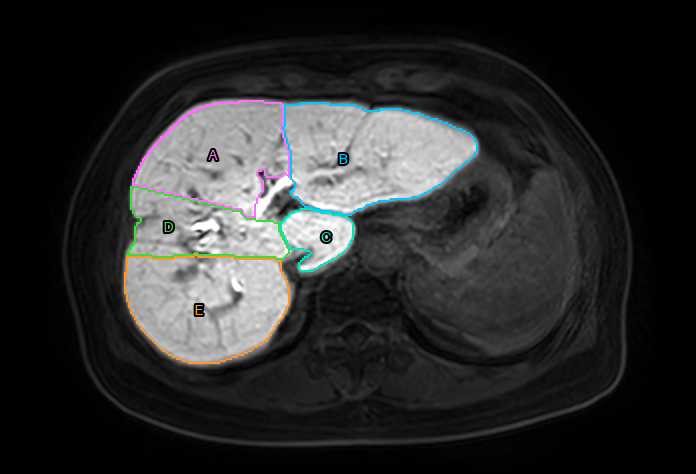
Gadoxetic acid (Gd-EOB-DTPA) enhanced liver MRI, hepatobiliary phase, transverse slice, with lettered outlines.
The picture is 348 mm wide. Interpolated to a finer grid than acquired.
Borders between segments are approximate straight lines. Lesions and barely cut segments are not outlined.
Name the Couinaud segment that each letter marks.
A: segment IV
B: segment II
C: segment I
D: segment VIII
E: segment VII